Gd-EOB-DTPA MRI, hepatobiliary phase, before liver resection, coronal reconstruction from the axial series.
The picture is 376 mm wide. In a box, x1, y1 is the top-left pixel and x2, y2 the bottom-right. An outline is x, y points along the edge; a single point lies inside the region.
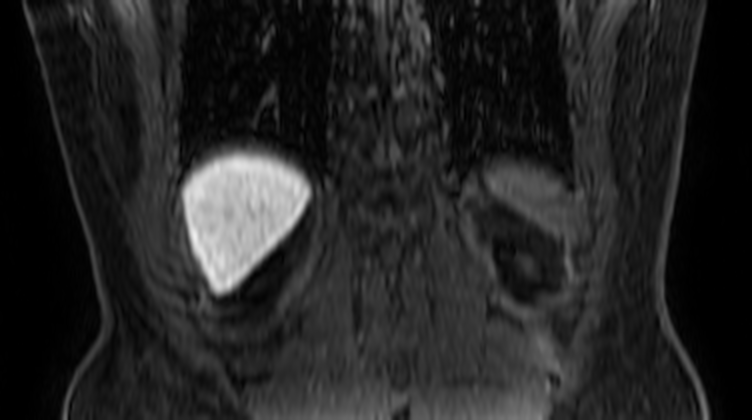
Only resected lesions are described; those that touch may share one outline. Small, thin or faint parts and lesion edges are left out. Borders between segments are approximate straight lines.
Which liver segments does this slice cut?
Couinaud segments VI and VII.
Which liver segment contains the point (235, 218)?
Couinaud segment VI.